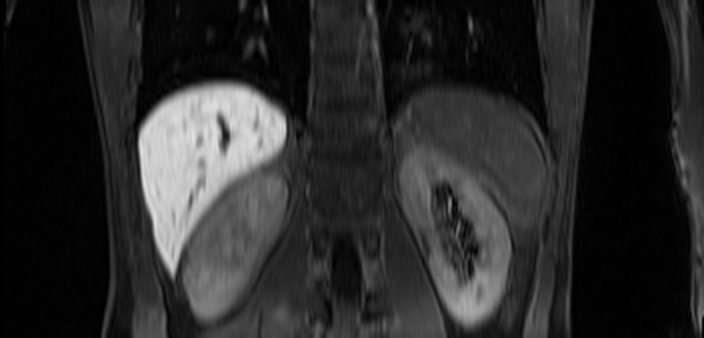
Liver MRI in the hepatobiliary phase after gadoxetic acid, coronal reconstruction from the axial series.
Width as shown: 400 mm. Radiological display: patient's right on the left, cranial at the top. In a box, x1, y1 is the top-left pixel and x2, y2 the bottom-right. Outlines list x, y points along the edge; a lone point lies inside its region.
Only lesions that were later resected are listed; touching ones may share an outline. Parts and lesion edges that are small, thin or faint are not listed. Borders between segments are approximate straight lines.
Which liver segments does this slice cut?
Segments 6 and 7.
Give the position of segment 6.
Outline 140,180 231,180 185,239 174,279 170,278 156,252 152,217 146,209.
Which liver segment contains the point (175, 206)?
Segment 6.
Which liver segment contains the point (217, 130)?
Segment 7.